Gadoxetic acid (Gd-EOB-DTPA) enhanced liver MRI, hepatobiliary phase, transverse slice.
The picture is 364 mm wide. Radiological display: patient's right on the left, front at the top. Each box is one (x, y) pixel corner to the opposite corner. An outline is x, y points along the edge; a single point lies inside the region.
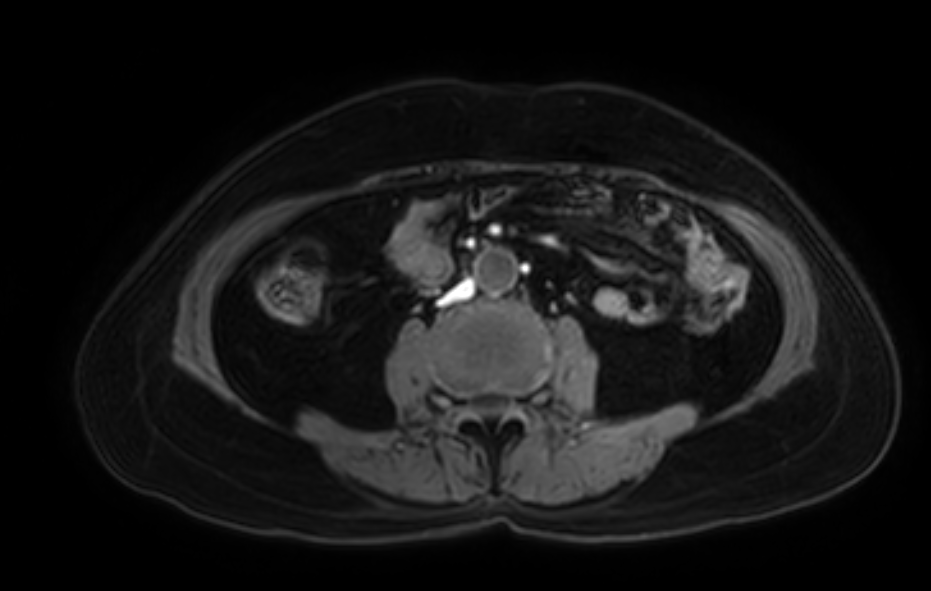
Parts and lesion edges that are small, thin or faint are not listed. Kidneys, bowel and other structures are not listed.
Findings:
- Right paraspinal muscle group (erector spinae): outline 453,431 475,440 488,465 488,484 458,500 420,501 368,485 340,473 318,447 405,444
- Left paraspinal muscle group (erector spinae): outline 568,425 576,429 639,425 656,434 663,447 641,473 577,500 534,501 507,487 501,461 509,443